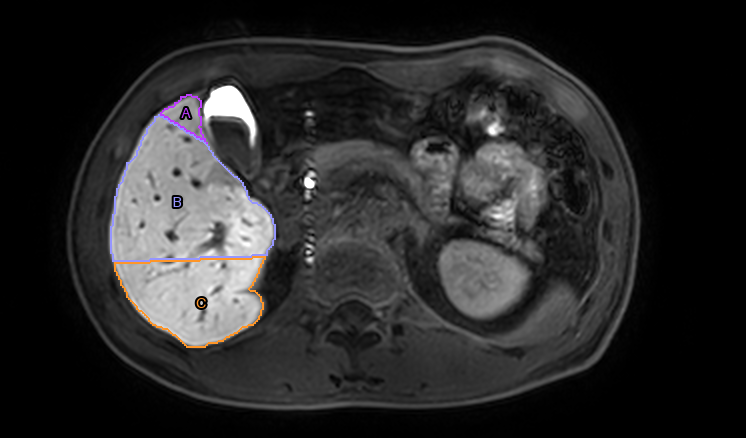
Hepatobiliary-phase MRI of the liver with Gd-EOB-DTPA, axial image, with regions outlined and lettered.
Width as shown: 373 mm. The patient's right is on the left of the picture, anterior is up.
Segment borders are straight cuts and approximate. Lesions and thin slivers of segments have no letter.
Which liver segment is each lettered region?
A: segment IV
B: segment V
C: segment VI